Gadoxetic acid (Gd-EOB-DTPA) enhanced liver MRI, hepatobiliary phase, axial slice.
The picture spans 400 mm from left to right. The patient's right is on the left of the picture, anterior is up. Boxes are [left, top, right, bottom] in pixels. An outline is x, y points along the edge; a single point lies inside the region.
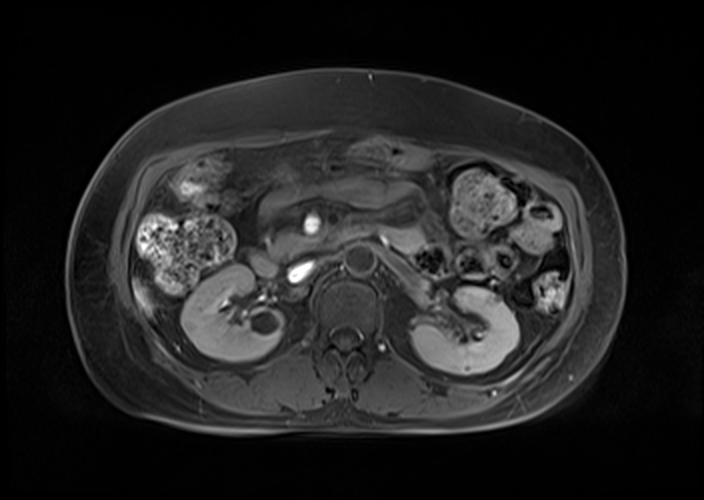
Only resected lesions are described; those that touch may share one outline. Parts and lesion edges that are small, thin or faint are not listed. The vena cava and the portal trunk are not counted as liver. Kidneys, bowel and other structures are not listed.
{"liver": "[132, 278, 151, 311]", "right paraspinal muscle group": "[206, 356, 335, 411]", "left paraspinal muscle group": "[350, 360, 485, 415]"}
No resected lesion lies on this slice.